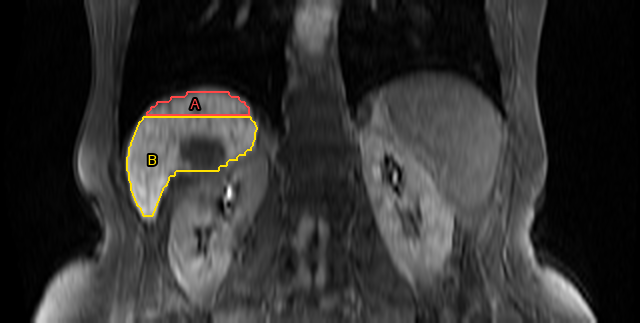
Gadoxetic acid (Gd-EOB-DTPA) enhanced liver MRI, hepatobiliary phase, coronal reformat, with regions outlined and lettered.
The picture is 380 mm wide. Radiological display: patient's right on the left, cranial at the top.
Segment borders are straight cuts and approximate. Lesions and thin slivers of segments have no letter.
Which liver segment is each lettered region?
A: segment VII
B: segment VI